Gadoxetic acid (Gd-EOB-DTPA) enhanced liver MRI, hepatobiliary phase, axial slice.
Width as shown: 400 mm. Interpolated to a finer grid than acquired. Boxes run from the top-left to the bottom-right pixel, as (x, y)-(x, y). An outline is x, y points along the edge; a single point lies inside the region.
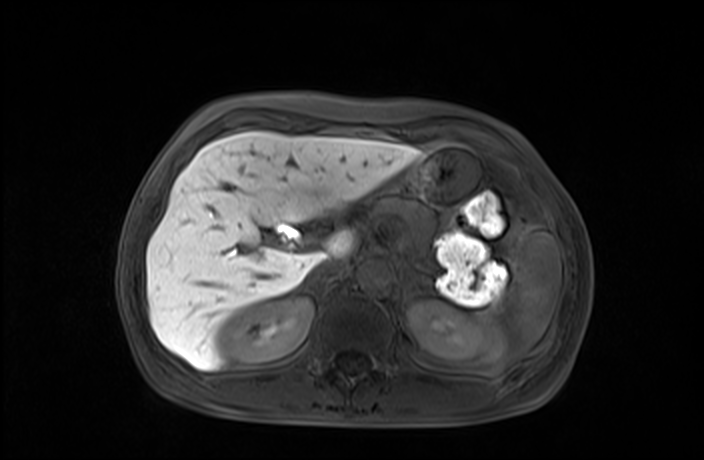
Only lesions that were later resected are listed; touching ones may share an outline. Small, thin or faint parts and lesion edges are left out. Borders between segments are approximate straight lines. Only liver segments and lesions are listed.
Segment I (caudate lobe) lies at (340, 246). Segment III (left lateral section, inferior) lies at (334, 171). Segment IV (left medial section) lies at (259, 162). Segment V (right anterior section, inferior): (210, 230). Segment VI (right posterior section, inferior) lies at (187, 314).